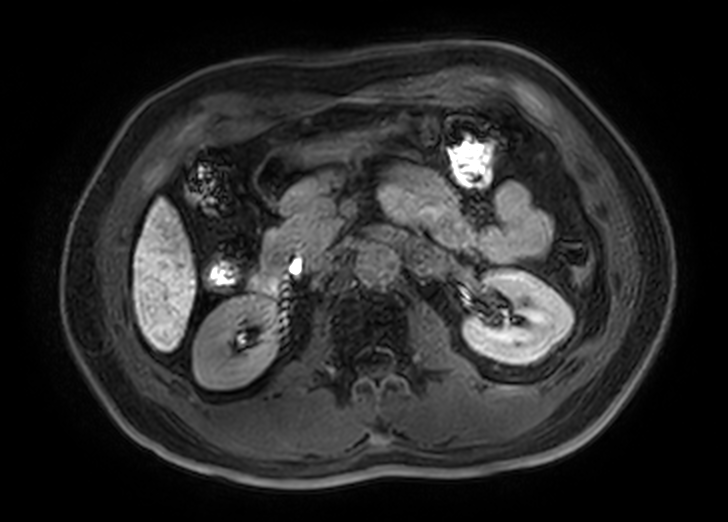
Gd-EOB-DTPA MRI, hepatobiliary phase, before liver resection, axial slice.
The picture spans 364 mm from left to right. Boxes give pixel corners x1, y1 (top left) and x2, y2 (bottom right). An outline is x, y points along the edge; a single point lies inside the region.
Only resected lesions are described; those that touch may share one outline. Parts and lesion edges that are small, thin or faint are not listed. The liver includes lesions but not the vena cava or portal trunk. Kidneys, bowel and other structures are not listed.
{"liver": "x1=134 y1=200 x2=193 y2=349", "right back muscle group (paraspinal)": "x1=206 y1=392 x2=371 y2=457", "left back muscle group (paraspinal)": "x1=382 y1=382 x2=537 y2=447"}
No lesion that was later resected is cut by this slice.